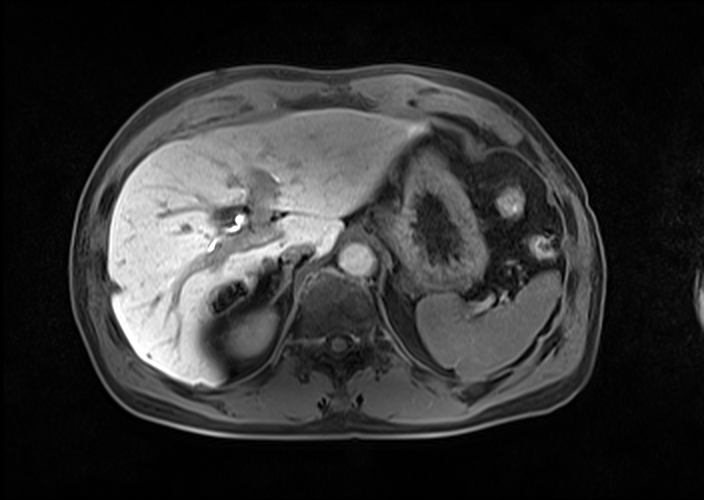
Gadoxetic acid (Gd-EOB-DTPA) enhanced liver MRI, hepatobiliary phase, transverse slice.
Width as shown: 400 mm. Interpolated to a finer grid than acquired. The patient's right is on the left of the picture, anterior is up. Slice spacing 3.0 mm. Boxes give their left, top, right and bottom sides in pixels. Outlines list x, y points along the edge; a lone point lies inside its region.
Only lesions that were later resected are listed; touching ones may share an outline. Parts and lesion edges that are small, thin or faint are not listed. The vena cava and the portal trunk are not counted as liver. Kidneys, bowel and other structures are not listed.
Liver: outline (326, 108) (425, 122) (425, 131) (389, 164) (367, 199) (339, 218) (343, 229) (325, 255) (316, 257) (313, 243) (292, 243) (277, 259) (261, 258) (251, 289) (241, 279) (219, 286) (211, 317) (201, 326) (203, 347) (227, 376) (219, 387) (190, 387) (148, 365) (128, 343) (106, 283) (114, 206) (128, 176) (160, 146) (196, 132). Spleen: outline (538, 274) (553, 274) (559, 280) (551, 313) (539, 324) (535, 337) (505, 363) (487, 371) (450, 369) (426, 347) (416, 323) (416, 308) (426, 296) (453, 296) (453, 319) (471, 324) (495, 312) (496, 308) (513, 304) (516, 296).
This slice passes through no resected lesion.